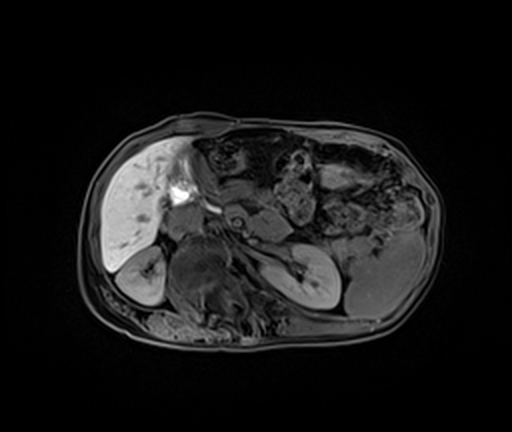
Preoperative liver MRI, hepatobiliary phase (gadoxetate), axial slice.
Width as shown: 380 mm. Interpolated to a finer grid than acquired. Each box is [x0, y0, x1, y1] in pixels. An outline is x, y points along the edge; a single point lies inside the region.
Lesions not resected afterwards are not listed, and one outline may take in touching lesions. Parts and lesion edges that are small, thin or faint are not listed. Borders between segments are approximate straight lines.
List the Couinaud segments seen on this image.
Segments V and VI.
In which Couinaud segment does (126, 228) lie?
Segment VI.
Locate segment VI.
Outline 108,186 113,186 120,194 157,220 153,241 132,253 115,271 110,271 102,259 102,204.
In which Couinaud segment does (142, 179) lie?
Segment V.